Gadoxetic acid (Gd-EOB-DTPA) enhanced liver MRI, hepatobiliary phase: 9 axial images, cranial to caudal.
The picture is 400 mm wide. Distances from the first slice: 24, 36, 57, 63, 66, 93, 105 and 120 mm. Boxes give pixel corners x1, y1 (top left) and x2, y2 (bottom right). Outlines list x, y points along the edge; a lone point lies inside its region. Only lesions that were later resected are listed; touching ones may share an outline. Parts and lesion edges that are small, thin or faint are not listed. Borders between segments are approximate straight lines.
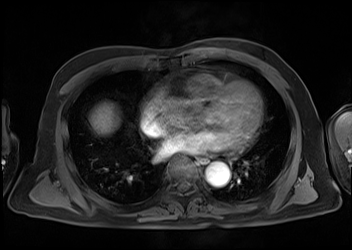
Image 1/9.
Cuts segments IV and VIII.
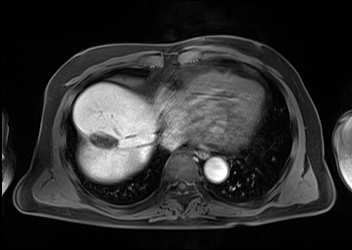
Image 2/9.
Cuts segments IV, VII and VIII.
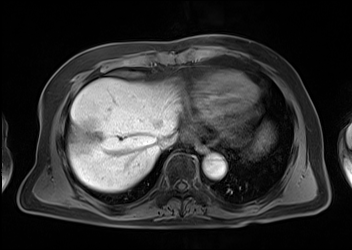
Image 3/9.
Cuts segments II, IV, VII and VIII.
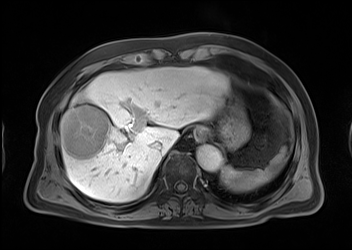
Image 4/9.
Cuts segments I, II, IV, VII and VIII. Lesion at x1=60 y1=107 x2=107 y2=159, located in segment VIII, longest diameter 62 mm here, darker than the surrounding parenchyma.
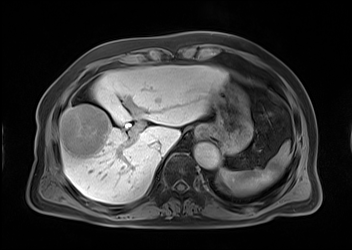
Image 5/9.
Cuts segments I, III, IV, VII and VIII. Lesion at x1=58 y1=107 x2=107 y2=159, lying in segment VIII, measuring 63 mm on this slice, hypointense relative to the liver.
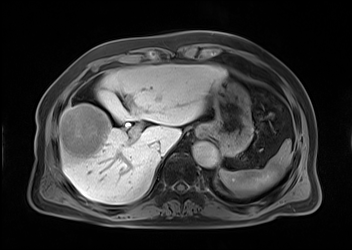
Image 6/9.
Cuts segments I, III, IV, V and VI. Lesion at x1=60 y1=106 x2=108 y2=158, located in segment V, measuring 61 mm on this slice, hypointense to the surrounding liver.
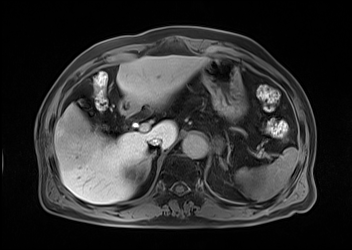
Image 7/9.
Cuts segments I, III, V and VI.
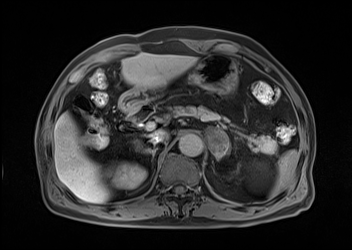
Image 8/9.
Cuts segments III, V and VI.
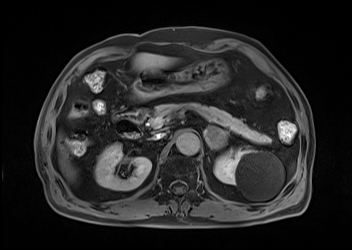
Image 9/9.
Cuts segments III and VI.
Summary: lesion in segments V and VIII, up to 63 mm across; later resected. Pathology after resection: hepatocellular carcinoma.